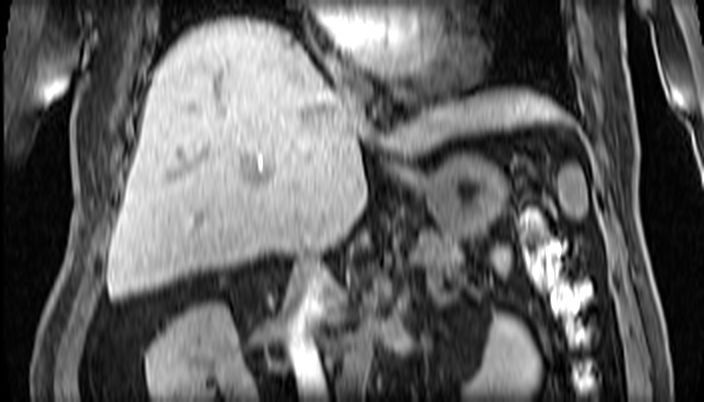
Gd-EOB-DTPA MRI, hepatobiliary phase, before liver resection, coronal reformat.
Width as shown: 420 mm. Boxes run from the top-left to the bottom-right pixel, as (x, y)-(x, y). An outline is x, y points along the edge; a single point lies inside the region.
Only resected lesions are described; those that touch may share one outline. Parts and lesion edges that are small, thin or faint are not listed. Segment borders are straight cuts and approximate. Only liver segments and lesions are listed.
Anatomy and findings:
- Segment 1: outline (343, 130) (355, 137) (359, 147) (365, 204) (357, 219) (338, 240) (329, 240) (326, 245) (301, 245) (304, 222) (300, 219) (302, 212) (294, 177) (304, 176) (310, 171) (328, 137) (338, 136)
- Segment 2: outline (344, 121) (357, 121) (357, 124) (363, 126) (363, 129) (367, 131) (367, 134) (363, 135) (360, 140) (357, 140) (354, 135) (349, 135) (348, 131) (344, 129) and outline (485, 95) (544, 95) (551, 106) (557, 106) (561, 119) (532, 120) (516, 130) (451, 135) (430, 150) (411, 150) (409, 154) (392, 149) (392, 137) (408, 126) (418, 126) (430, 111) (468, 111)
- Segment 4: outline (318, 85) (319, 89) (324, 90) (329, 96) (333, 106) (331, 114) (337, 121) (343, 121) (343, 129) (339, 134) (329, 135) (318, 150) (316, 137) (322, 129) (321, 125) (316, 124) (316, 121) (322, 119) (318, 114) (322, 109)
- Segment 5: outline (131, 165) (311, 166) (304, 175) (293, 177) (303, 222) (299, 240) (296, 245) (267, 245) (232, 265) (187, 270) (185, 275) (173, 275) (159, 285) (121, 285) (119, 295) (110, 295) (110, 247)
- Segment 8: outline (221, 20) (254, 20) (257, 25) (270, 25) (281, 31) (293, 50) (305, 56) (317, 76) (321, 101) (317, 111) (321, 119) (315, 121) (321, 129) (315, 137) (314, 165) (132, 164) (158, 66) (181, 40) (203, 25) (218, 25)
No resected lesion lies on this slice.